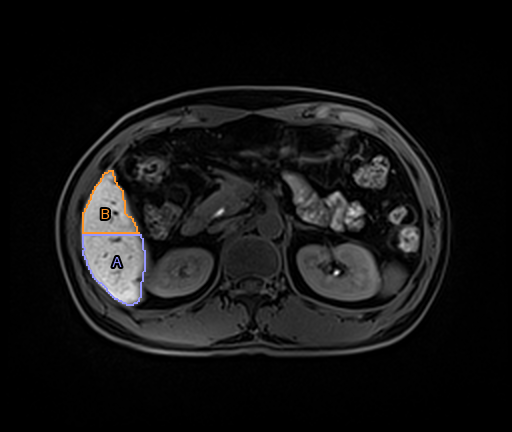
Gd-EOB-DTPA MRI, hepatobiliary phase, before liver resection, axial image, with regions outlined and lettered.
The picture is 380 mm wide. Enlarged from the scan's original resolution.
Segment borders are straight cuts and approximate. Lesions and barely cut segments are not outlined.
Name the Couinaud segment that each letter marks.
A: segment 6
B: segment 5